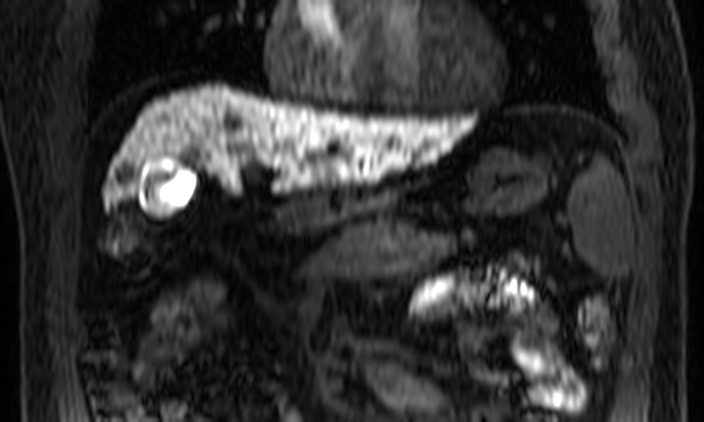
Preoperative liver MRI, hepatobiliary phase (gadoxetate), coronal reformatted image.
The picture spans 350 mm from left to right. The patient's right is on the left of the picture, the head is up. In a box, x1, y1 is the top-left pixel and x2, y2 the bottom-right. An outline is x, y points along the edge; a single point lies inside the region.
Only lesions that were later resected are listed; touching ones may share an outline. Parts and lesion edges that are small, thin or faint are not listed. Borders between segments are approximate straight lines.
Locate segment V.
x1=102 y1=185 x2=133 y2=204.
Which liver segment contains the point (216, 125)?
Segment IV.
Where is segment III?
x1=276 y1=165 x2=405 y2=188.
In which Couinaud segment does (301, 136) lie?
Segment II.
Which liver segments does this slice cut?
Segments II, III, IV, V and VIII.